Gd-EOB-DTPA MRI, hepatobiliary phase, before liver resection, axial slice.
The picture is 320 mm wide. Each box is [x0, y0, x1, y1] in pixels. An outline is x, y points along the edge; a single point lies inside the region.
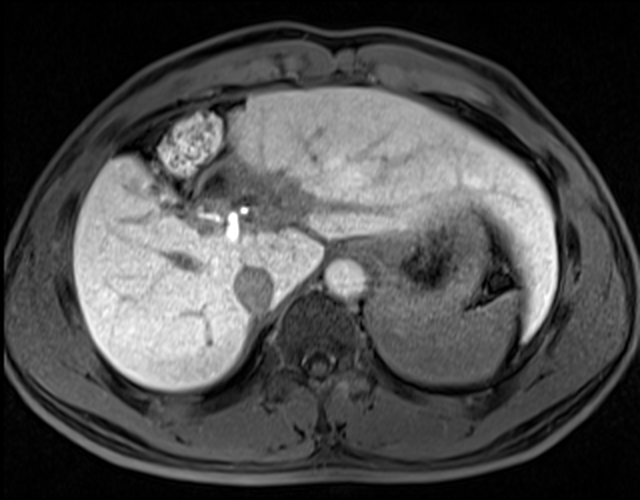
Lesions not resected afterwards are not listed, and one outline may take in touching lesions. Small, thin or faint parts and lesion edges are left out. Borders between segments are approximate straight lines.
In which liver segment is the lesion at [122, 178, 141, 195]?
Segment VIII.
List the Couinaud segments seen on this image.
Segments I, II, IV, VII and VIII.
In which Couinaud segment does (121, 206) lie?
Segment VIII (right anterior section, superior).
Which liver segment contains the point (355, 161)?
Segment II (left lateral section, superior).
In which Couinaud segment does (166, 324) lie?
Segment VII (right posterior section, superior).